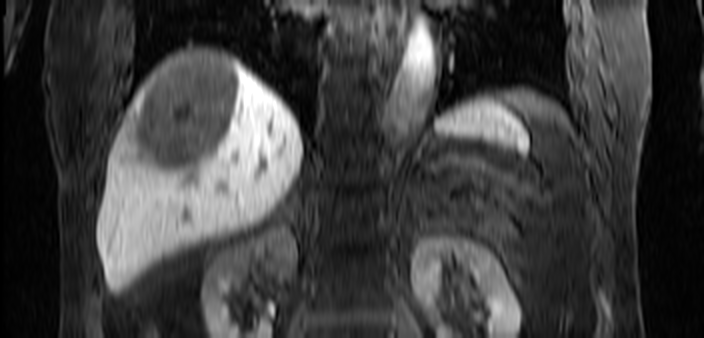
Gd-EOB-DTPA MRI, hepatobiliary phase, before liver resection, coronal reformat.
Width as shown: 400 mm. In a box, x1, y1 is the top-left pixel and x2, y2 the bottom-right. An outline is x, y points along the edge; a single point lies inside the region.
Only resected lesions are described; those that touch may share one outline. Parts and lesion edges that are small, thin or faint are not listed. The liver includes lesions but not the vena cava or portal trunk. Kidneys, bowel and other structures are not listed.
Anatomy and findings:
- Liver: x1=98 y1=48 x2=301 y2=295 and x1=436 y1=100 x2=529 y2=147
- Focal liver lesion: x1=132 y1=53 x2=239 y2=168; measuring 76 mm on this slice; hypointense relative to the liver